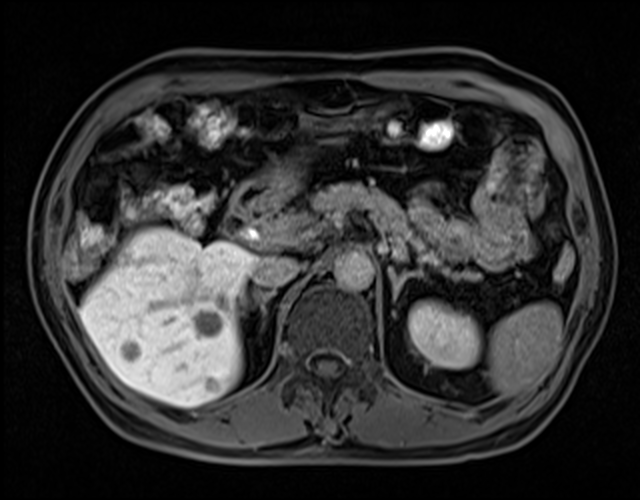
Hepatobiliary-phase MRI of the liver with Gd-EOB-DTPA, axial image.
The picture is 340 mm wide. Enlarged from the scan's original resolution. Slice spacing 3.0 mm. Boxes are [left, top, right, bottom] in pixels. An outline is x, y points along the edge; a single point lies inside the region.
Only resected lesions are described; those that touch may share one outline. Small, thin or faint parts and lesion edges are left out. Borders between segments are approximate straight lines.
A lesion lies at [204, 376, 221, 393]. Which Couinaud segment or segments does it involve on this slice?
Couinaud segment VI.
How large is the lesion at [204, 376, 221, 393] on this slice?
About 10 mm.
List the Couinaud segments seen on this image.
Couinaud segments V and VI.
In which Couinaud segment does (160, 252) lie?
Couinaud segment V.
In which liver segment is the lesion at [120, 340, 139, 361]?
Couinaud segment VI.
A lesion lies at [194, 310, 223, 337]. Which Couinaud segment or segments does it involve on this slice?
Couinaud segment VI.
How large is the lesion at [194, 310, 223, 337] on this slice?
About 17 mm.